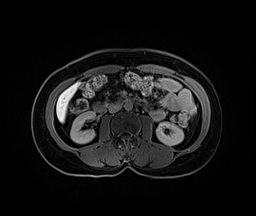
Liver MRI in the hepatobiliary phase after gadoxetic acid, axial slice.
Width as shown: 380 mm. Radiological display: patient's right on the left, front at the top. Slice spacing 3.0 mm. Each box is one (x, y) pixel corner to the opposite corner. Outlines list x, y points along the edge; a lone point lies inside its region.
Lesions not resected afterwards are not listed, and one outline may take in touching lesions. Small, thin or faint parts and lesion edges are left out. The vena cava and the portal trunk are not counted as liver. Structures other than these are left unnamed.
The liver is seen at outline 74,84 77,84 76,89 70,97 65,106 65,112 64,113 63,121 60,121 57,116 57,112 56,111 58,99 64,91 65,91. Right paraspinal muscle group (erector spinae): (82, 145) to (124, 166). Left paraspinal muscle group (erector spinae): (132, 144) to (172, 167).